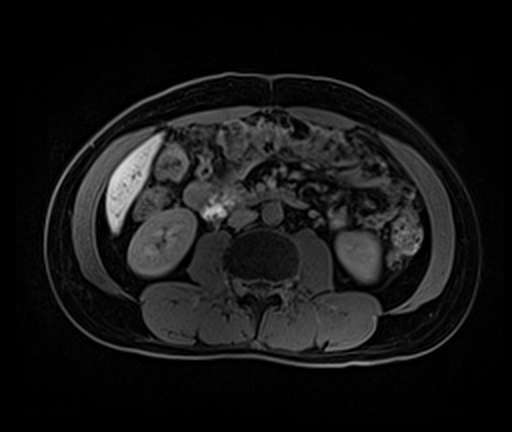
Gd-EOB-DTPA MRI, hepatobiliary phase, before liver resection, transverse slice.
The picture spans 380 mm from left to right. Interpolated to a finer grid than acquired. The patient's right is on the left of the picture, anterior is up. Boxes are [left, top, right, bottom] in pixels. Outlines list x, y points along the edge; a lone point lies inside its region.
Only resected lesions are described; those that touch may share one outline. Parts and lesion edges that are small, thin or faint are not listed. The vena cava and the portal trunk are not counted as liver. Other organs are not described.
The liver occupies outline 154,136 159,136 159,145 149,162 147,175 137,193 131,198 119,229 114,231 110,227 106,211 110,180 118,166 134,150. Right back muscle group (paraspinal): [142, 298, 253, 343]. The left back muscle group (paraspinal) occupies [262, 302, 375, 349].
No resected lesion lies on this slice.